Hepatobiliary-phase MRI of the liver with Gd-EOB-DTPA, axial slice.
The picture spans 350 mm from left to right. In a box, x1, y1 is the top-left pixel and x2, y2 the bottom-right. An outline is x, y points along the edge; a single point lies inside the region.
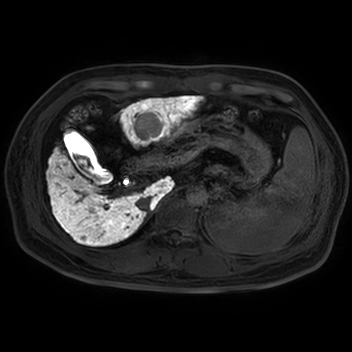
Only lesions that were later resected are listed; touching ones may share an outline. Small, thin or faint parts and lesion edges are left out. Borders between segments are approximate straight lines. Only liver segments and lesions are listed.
Segment I (caudate lobe) lies at outline 166,177 169,177 171,179 173,182 173,185 171,189 156,203 156,205 154,207 153,210 150,211 151,209 150,205 152,199 150,196 143,196 142,194 147,187. Segment III (left lateral section, inferior) lies at outline 180,96 195,96 199,97 199,99 195,103 193,109 177,124 172,126 166,134 145,143 135,143 128,137 121,121 121,114 124,109 147,99. Segment V (right anterior section, inferior) occupies outline 55,151 64,156 74,171 93,187 99,195 107,200 113,201 132,196 136,197 61,220 60,223 53,212 46,177 49,158. Segment VI (right posterior section, inferior) lies at outline 137,197 133,205 146,214 144,219 127,238 111,245 92,247 83,244 77,241 61,225 61,221 102,208 108,209 109,206. Focal liver lesion: outline 147,112 153,113 157,116 161,122 162,128 161,133 157,137 150,137 147,140 142,140 135,133 134,123 138,116, lying in segment III, measuring 30 mm on this slice, darker than the surrounding parenchyma.